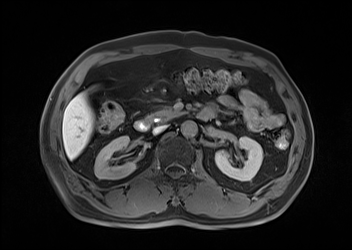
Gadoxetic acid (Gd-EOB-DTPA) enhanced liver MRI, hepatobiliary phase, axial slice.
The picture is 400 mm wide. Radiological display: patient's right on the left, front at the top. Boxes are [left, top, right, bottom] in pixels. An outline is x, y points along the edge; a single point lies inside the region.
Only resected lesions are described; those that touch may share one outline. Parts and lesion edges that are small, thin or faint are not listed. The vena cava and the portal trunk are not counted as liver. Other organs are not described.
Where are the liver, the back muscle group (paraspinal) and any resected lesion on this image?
Liver: outline 82,93 86,95 90,107 92,117 91,128 84,148 73,160 70,160 62,138 63,118 68,103. The right back muscle group (paraspinal) is seen at outline 141,179 153,182 156,187 168,185 171,188 171,193 163,209 157,212 150,211 129,215 117,213 107,205 105,197 108,193 121,190 122,193 126,195 130,187. The left back muscle group (paraspinal) lies at outline 202,182 220,188 225,195 228,193 240,193 245,195 248,198 247,207 240,212 228,215 213,215 190,210 185,206 179,194 179,189 180,187 188,185 194,187 196,184.